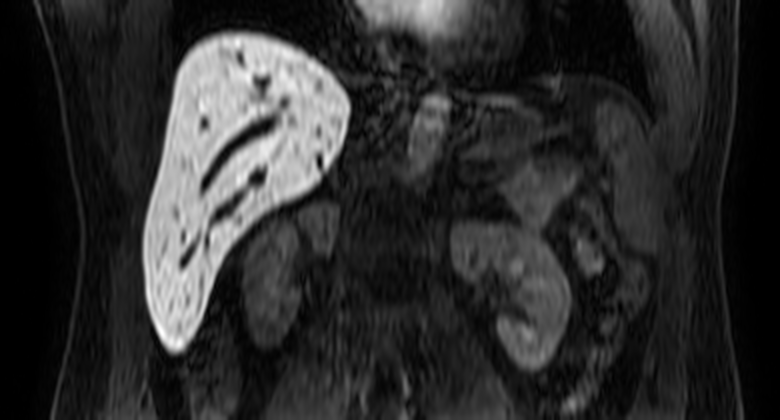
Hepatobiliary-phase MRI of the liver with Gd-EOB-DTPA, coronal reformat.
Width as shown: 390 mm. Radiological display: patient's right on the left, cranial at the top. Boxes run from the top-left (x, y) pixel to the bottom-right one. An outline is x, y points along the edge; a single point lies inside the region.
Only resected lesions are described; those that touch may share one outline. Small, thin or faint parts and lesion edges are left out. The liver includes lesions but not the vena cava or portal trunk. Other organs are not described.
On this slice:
- Liver: (142, 32) to (349, 355)
- Spleen: (600, 104) to (661, 251)
No resected lesion lies on this slice.